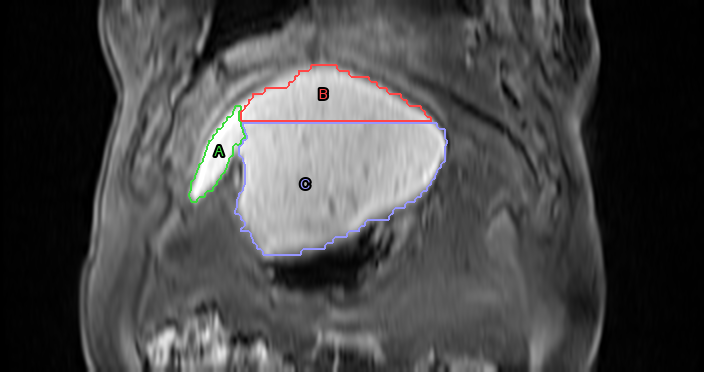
Hepatobiliary-phase MRI of the liver with Gd-EOB-DTPA, coronal reconstruction from the axial series, with lettered outlines.
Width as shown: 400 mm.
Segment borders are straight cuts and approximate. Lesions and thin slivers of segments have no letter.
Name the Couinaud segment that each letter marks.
A: segment IV
B: segment II
C: segment III